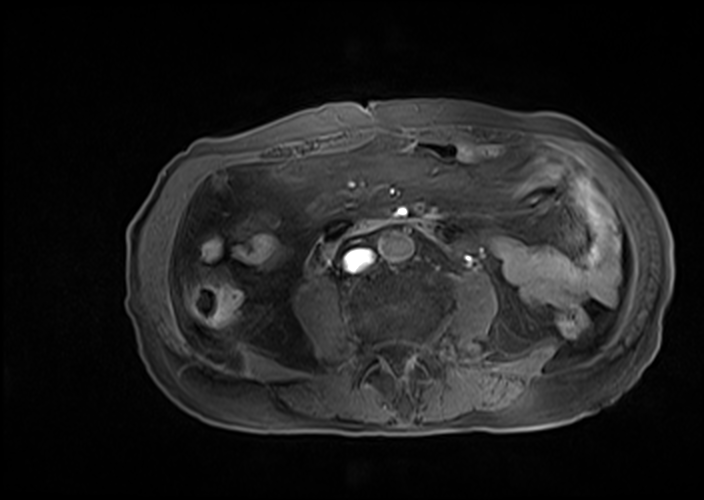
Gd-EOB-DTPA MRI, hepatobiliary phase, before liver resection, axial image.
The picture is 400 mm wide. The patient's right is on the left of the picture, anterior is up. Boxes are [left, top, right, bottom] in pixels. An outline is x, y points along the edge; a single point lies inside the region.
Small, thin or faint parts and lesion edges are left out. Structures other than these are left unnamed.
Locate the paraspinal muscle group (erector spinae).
The right paraspinal muscle group (erector spinae) occupies [276, 372, 393, 419]. The left paraspinal muscle group (erector spinae) is seen at [418, 366, 521, 421].